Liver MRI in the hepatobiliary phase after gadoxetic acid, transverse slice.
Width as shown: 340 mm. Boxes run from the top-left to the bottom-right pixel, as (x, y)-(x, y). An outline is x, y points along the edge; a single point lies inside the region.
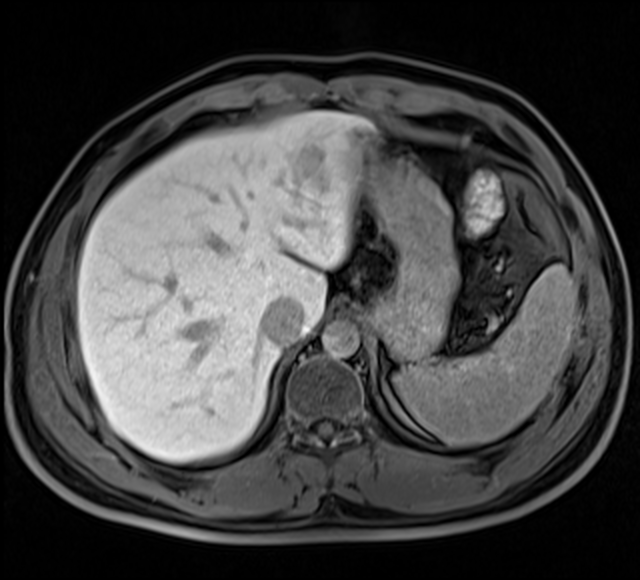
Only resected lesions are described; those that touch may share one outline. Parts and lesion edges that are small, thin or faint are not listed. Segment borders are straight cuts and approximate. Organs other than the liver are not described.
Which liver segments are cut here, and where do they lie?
S1: outline (284, 254) (321, 270) (327, 282) (323, 313) (303, 335) (304, 310) (300, 304) (289, 297) (274, 297) (270, 287) (272, 262). S2: outline (316, 110) (341, 112) (367, 122) (367, 127) (353, 134) (355, 161) (345, 251) (341, 259) (327, 269) (318, 269) (284, 247) (280, 194) (268, 125) (286, 116). S4 is seen at outline (260, 126) (269, 126) (285, 248) (285, 253) (271, 262) (269, 279) (138, 173) (192, 138). S7: outline (220, 324) (259, 324) (261, 333) (279, 352) (265, 384) (261, 413) (251, 431) (225, 451) (183, 461) (156, 457) (134, 445) (114, 427) (100, 403) (84, 359) (80, 328). S8: outline (136, 174) (269, 280) (275, 299) (265, 308) (259, 323) (80, 327) (78, 278) (90, 228) (104, 204). Hepatic lesion: outline (304, 142) (317, 144) (325, 152) (321, 169) (327, 172) (331, 180) (329, 189) (325, 193) (320, 193) (312, 185) (311, 177) (309, 179) (300, 177) (296, 154), lying in S2, 29 mm across on this slice, hypointense relative to the liver.